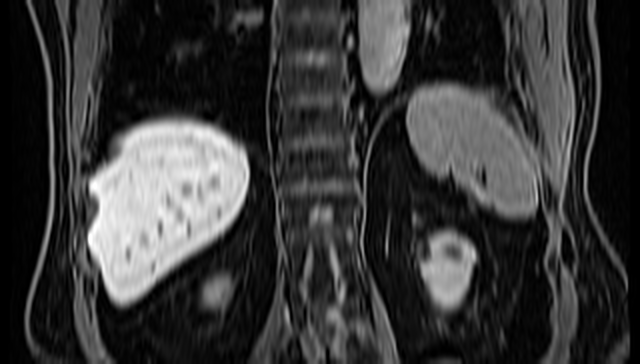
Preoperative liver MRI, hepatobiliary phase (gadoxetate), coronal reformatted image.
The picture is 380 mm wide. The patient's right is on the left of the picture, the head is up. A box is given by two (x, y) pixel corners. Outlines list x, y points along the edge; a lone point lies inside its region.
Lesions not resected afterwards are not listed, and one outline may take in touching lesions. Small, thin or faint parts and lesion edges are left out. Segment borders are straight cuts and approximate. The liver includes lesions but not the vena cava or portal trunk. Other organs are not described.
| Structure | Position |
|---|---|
| liver | (88, 121)-(251, 307) |
| spleen | (406, 81)-(535, 216) |
This slice passes through no resected lesion.